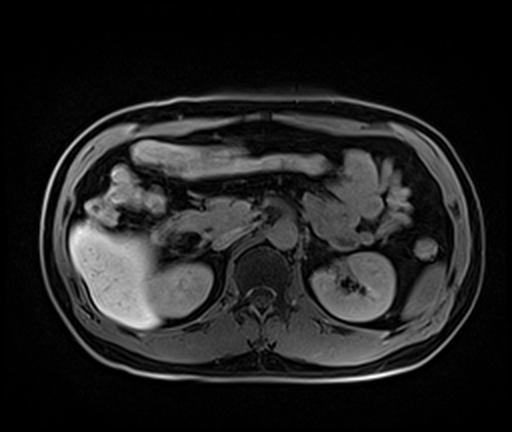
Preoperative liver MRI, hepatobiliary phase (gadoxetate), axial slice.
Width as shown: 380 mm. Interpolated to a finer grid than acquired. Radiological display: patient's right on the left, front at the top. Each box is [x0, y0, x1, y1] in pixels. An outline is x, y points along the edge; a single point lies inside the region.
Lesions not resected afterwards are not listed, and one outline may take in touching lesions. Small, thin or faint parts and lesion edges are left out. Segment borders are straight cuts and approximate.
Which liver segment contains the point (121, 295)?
Segment VI.
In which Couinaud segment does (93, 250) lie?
Segment V.
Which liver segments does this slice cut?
Segments V and VI.